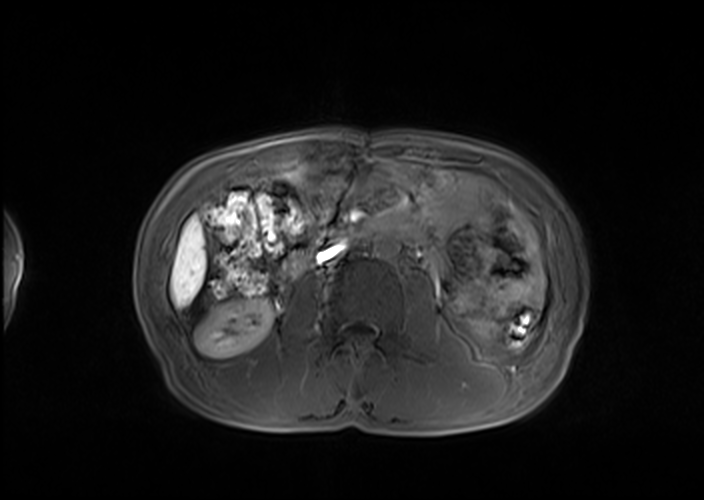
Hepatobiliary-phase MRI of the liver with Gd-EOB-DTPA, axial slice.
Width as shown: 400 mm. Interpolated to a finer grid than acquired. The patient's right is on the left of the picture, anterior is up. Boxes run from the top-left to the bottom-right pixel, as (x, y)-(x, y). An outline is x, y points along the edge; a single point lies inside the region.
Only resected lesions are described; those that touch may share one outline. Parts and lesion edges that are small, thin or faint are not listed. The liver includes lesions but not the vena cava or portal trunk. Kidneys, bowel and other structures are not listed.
Liver: outline (196, 212) (203, 224) (207, 269) (201, 289) (191, 303) (185, 309) (176, 309) (170, 301) (170, 276) (182, 230). The right back muscle group (paraspinal) lies at outline (296, 354) (313, 354) (316, 366) (335, 362) (347, 368) (349, 381) (329, 415) (295, 419) (258, 417) (226, 397) (218, 387) (216, 376) (220, 368) (277, 362). The left back muscle group (paraspinal) lies at outline (400, 360) (418, 364) (489, 362) (505, 382) (507, 395) (499, 405) (465, 417) (376, 417) (372, 404) (366, 399) (366, 374) (374, 366) (395, 370).
This slice passes through no resected lesion.